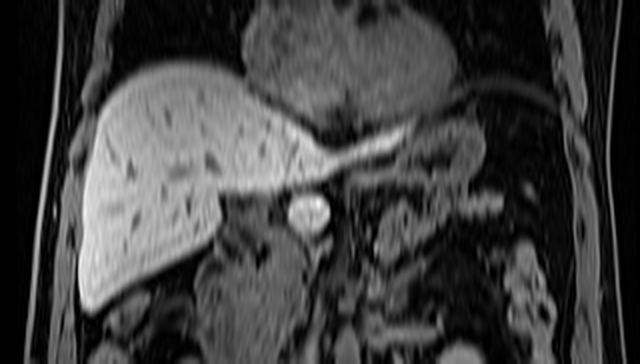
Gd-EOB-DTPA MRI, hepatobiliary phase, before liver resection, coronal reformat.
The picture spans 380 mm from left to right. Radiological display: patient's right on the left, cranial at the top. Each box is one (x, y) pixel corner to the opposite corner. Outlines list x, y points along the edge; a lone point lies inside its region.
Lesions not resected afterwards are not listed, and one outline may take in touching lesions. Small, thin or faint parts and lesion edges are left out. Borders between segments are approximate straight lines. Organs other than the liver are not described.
Segment I (caudate lobe): outline 299,192 312,192 327,203 329,216 318,232 295,232 290,226 288,208. Segment II (left lateral section, superior): outline 389,126 410,126 411,130 388,151 367,156 364,161 351,161 333,171 326,181 286,181 286,163 296,145 298,127 317,147 340,157. Segment IV (left medial section) lies at outline 214,66 230,71 249,96 254,96 267,111 276,111 297,127 295,145 285,163 285,185 280,191 224,191 218,175 218,117 210,94. Segment V (right anterior section, inferior): outline 82,207 219,207 219,221 215,231 200,247 195,247 192,252 183,252 174,262 165,262 154,272 143,272 140,277 133,277 99,307 84,307 78,281 84,236. Segment VIII (right anterior section, superior) is seen at outline 155,61 206,61 213,66 209,94 219,132 217,175 223,188 217,198 219,206 82,206 86,173 106,102 119,86.